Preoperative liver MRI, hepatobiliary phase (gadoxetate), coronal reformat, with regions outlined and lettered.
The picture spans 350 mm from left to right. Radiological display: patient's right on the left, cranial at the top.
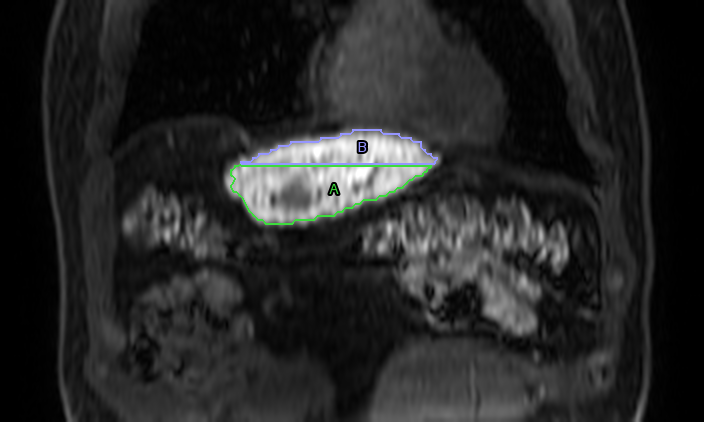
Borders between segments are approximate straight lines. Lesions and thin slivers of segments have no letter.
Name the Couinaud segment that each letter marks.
A: S3
B: S2